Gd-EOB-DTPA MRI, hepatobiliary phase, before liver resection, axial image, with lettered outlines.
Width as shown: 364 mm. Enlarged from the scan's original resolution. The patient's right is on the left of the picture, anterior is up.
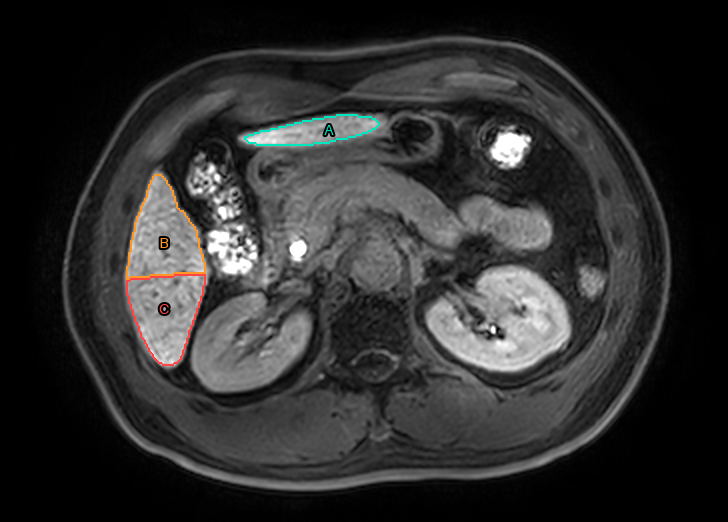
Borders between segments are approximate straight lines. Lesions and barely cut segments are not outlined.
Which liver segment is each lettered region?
A: segment III
B: segment V
C: segment VI